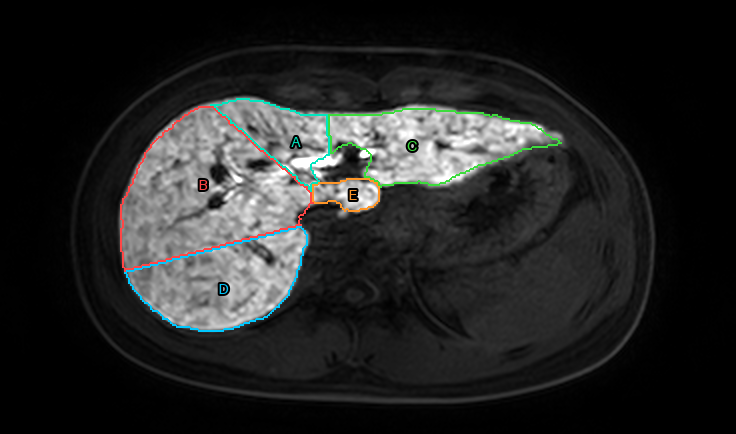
Gadoxetic acid (Gd-EOB-DTPA) enhanced liver MRI, hepatobiliary phase, axial slice, with lettered outlines.
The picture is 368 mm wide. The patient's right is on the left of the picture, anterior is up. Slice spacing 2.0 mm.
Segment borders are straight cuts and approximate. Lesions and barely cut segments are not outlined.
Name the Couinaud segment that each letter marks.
A: segment 4
B: segment 8
C: segment 3
D: segment 7
E: segment 1